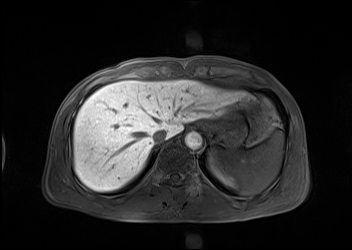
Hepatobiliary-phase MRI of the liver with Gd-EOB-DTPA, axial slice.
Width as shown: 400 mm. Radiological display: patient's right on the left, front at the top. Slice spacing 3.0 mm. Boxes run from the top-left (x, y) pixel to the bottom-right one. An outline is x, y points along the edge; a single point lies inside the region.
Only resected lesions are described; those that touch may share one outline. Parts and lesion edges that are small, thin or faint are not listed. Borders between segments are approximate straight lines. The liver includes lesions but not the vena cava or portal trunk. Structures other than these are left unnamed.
Liver: outline 179,79 195,80 220,89 246,91 256,98 245,96 234,101 225,107 226,110 218,117 200,117 183,123 183,130 166,140 164,139 164,130 156,131 151,136 153,146 143,167 119,189 99,191 84,184 73,164 73,124 86,98 98,88 118,80. The spleen is seen at outline 278,131 281,132 283,141 281,165 279,169 276,172 275,176 257,191 244,192 241,188 238,177 227,170 231,168 236,170 247,169 249,165 253,162 262,144 267,144.